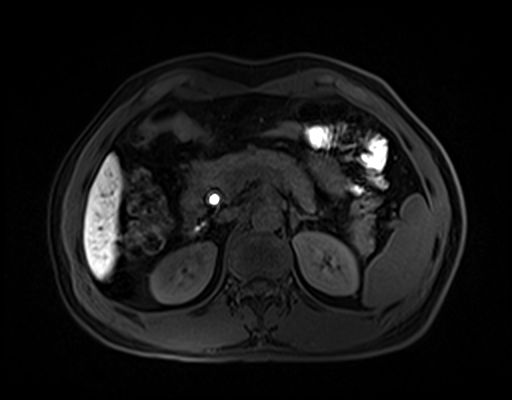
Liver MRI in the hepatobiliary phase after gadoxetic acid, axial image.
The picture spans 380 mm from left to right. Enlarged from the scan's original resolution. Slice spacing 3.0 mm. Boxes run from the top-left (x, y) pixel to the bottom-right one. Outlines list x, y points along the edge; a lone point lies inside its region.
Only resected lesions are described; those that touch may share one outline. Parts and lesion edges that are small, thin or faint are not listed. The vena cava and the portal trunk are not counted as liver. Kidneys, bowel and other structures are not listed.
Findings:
- Liver: (84, 154) to (119, 277)
- Spleen: (362, 198) to (431, 305)
- Right paraspinal musculature: (146, 304) to (255, 347)
- Left paraspinal musculature: (266, 304) to (379, 347)
No resected lesion lies on this slice.